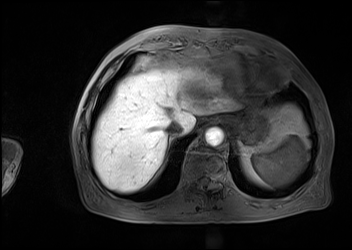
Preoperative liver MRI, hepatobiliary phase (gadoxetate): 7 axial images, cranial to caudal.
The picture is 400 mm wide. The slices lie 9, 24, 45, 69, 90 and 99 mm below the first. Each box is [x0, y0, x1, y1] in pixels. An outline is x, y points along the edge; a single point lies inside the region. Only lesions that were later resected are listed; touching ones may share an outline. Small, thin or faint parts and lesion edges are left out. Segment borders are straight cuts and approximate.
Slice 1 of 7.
Shows segments I, II, IV, VII and VIII. Liver lesion at [186, 82, 215, 109] and [202, 61, 214, 73], in segment II, 35 mm across on this slice (largest piece), hypointense to the surrounding liver.
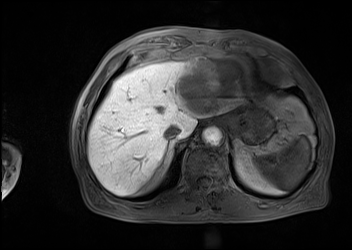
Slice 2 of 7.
Shows segments I, II, IV, VII and VIII. Liver lesion at [179, 58, 237, 114], located in segment II, 72 mm across on this slice, hypointense to the surrounding liver.
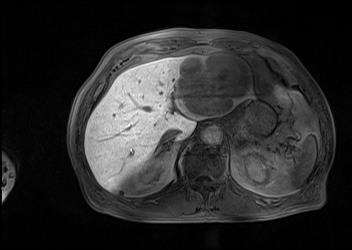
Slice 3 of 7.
Shows segments I, II, IV, VII and VIII. Liver lesion at [175, 54, 251, 117], lying in segment II, measuring 91 mm on this slice, hypointense relative to the liver.
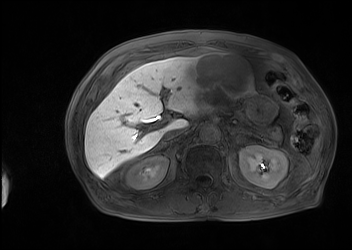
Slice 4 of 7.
Shows segments I, III, IV, V and VI. Liver lesion at [187, 54, 250, 109], in segment III, 76 mm across on this slice, darker than the surrounding parenchyma.
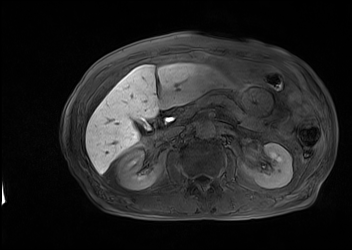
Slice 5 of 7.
Shows segments III, IV, V and VI.
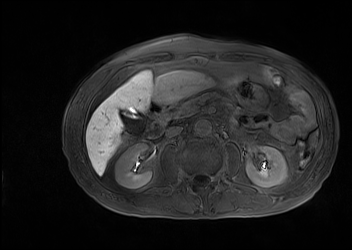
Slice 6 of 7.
Shows segments III, IV, V and VI.
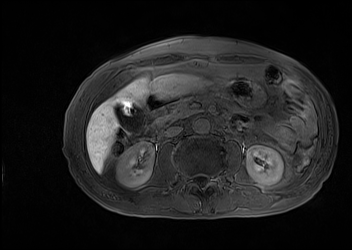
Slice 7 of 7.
Shows segments III, IV, V and VI.
Summary: liver lesion in segment II, partly also segment III, up to 91 mm across; later resected. Pathology result on record: hepatocellular carcinoma. Pathology of the surrounding liver: fibrosis or cirrhosis.